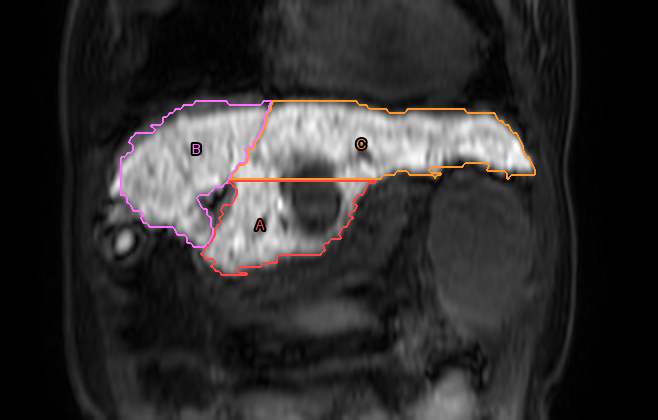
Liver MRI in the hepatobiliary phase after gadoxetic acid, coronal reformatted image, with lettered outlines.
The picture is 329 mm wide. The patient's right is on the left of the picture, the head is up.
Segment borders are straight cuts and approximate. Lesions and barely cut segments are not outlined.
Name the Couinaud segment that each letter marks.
A: segment III (left lateral section, inferior)
B: segment IV (left medial section)
C: segment II (left lateral section, superior)